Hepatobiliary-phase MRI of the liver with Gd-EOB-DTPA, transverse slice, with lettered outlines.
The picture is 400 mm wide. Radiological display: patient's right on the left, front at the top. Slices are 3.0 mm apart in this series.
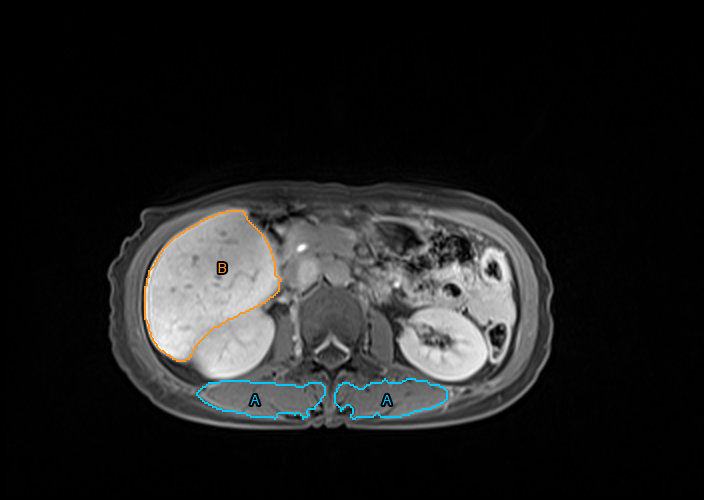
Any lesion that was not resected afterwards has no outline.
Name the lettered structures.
A: paraspinal muscle group (erector spinae)
B: liver